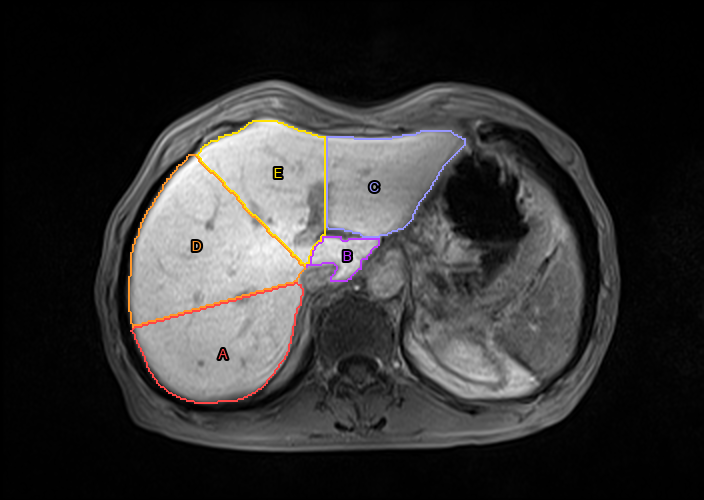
Liver MRI in the hepatobiliary phase after gadoxetic acid, transverse slice, with lettered outlines.
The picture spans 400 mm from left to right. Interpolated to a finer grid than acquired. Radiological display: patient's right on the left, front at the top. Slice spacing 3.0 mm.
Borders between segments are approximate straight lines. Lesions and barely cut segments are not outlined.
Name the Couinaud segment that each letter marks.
A: segment VII (right posterior section, superior)
B: segment I (caudate lobe)
C: segment III (left lateral section, inferior)
D: segment VIII (right anterior section, superior)
E: segment IV (left medial section)